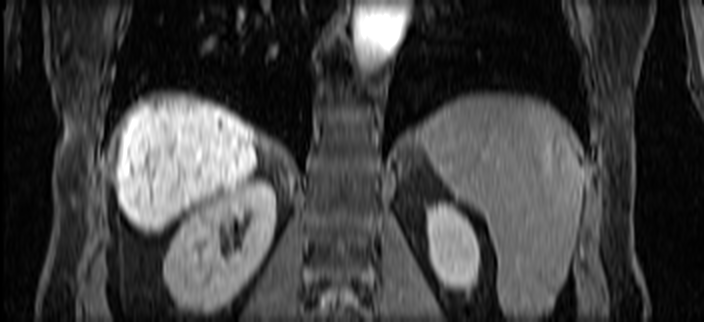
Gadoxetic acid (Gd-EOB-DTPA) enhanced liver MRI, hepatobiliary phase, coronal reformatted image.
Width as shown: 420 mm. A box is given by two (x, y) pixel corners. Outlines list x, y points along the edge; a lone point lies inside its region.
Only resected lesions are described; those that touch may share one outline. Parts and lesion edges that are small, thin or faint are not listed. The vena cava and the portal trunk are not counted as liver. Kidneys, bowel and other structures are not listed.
The liver is seen at (114, 96)-(257, 230). The spleen lies at (424, 96)-(577, 321).